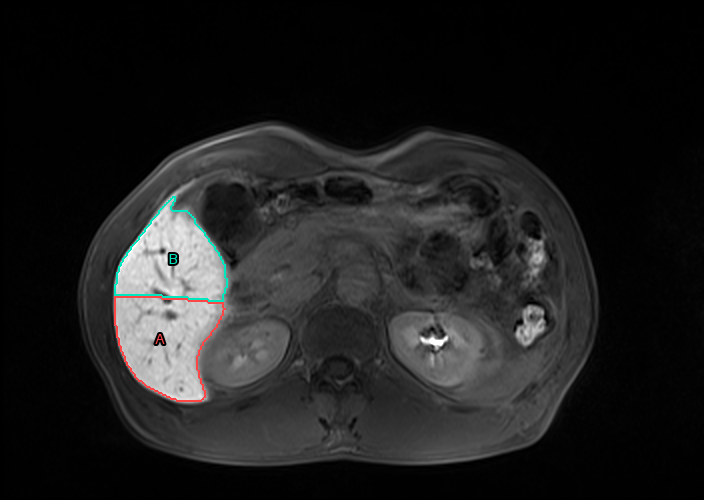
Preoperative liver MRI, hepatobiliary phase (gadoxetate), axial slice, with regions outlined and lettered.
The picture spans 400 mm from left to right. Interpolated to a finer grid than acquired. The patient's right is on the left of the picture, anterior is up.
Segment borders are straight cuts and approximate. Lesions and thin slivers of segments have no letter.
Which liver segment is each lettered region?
A: segment VI
B: segment V